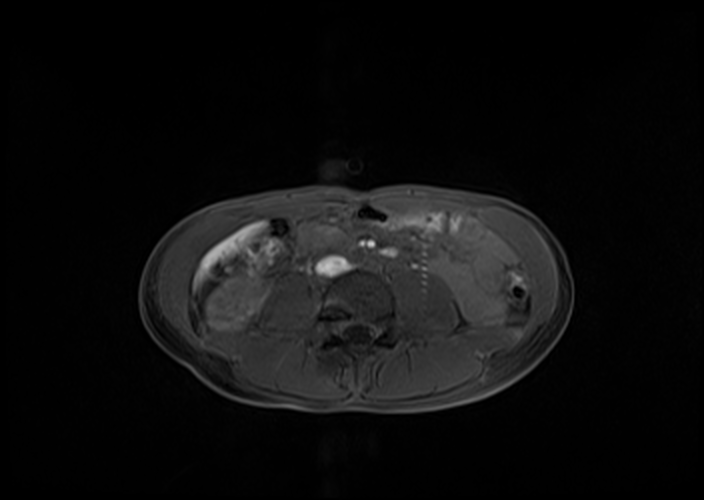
Hepatobiliary-phase MRI of the liver with Gd-EOB-DTPA, axial slice.
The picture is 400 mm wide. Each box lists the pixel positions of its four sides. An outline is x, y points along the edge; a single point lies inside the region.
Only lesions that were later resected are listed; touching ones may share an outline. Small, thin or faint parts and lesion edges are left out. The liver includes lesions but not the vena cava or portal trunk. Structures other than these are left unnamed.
On this slice:
- Liver: outline (260, 220) (265, 220) (267, 223) (245, 239) (228, 247) (219, 257) (216, 257) (203, 272) (194, 289) (194, 270) (206, 257) (206, 254) (214, 246) (233, 236) (236, 230)